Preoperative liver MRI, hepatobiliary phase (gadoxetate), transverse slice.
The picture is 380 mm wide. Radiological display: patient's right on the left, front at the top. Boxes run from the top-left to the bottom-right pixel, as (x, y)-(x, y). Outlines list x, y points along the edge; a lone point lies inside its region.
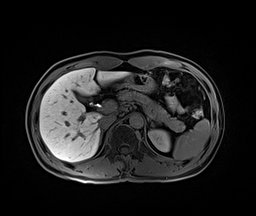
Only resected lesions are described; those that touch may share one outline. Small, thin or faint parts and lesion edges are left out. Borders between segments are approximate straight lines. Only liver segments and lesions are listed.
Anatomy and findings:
- Segment III: (97, 71)-(130, 83)
- Segment IV: outline (85, 68) (94, 69) (94, 74) (92, 79) (99, 87) (99, 89) (96, 93) (81, 93) (77, 90) (72, 89) (61, 78) (63, 75) (69, 72)
- Segment V: outline (59, 78) (72, 90) (75, 98) (83, 105) (85, 113) (94, 113) (98, 116) (96, 123) (40, 123) (40, 106) (42, 99) (47, 90)
- Segment VI: (40, 124)-(99, 161)